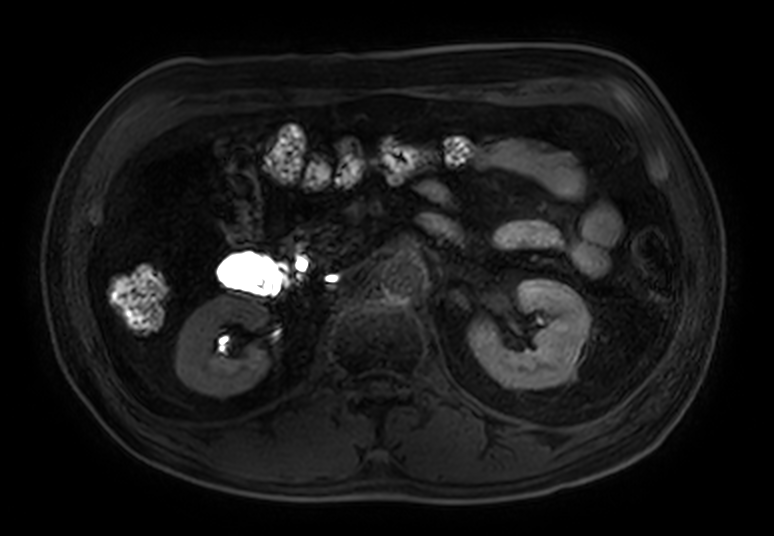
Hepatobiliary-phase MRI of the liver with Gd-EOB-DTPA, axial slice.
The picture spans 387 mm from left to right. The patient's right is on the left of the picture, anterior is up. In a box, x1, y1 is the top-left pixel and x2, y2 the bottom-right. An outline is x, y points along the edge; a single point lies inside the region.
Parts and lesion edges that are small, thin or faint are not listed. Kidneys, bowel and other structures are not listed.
The right paraspinal muscle group is seen at x1=212 y1=396 x2=371 y2=479. The left paraspinal muscle group occupies x1=386 y1=394 x2=551 y2=479.